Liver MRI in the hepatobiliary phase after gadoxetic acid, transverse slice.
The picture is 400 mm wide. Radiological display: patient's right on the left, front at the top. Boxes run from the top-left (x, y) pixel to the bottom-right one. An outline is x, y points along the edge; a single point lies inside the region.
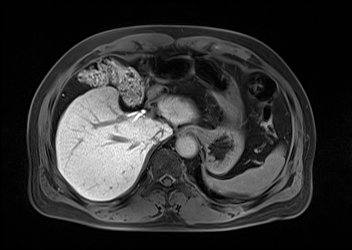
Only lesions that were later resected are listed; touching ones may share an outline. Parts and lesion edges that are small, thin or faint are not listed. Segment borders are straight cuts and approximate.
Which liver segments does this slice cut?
S1, S3, S4, S5 and S6.
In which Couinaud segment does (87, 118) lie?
S5.